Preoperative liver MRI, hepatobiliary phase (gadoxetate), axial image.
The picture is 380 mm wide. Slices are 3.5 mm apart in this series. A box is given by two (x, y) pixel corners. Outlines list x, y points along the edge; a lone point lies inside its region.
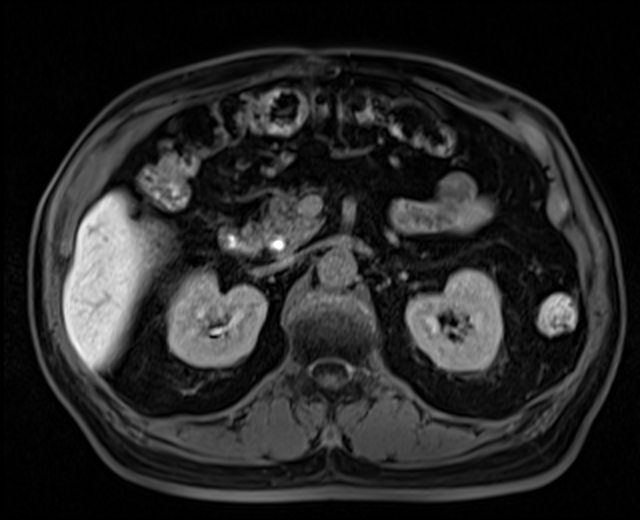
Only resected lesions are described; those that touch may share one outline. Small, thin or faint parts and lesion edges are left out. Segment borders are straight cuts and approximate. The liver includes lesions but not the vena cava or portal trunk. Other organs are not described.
The liver occupies outline (116, 190) (121, 190) (129, 198) (127, 213) (143, 230) (153, 254) (153, 263) (143, 293) (135, 300) (121, 355) (111, 365) (98, 369) (90, 367) (76, 351) (64, 325) (64, 284) (72, 269) (80, 222) (102, 198). The right paraspinal muscle group occupies outline (276, 396) (287, 396) (292, 404) (325, 404) (327, 419) (299, 457) (220, 455) (188, 445) (180, 437) (186, 428) (217, 426) (229, 428) (229, 433) (239, 438) (248, 414). Left paraspinal muscle group: outline (366, 398) (372, 402) (399, 400) (415, 408) (424, 424) (437, 422) (455, 428) (473, 436) (475, 443) (457, 455) (415, 461) (372, 459) (356, 453) (338, 421) (338, 412) (342, 404).